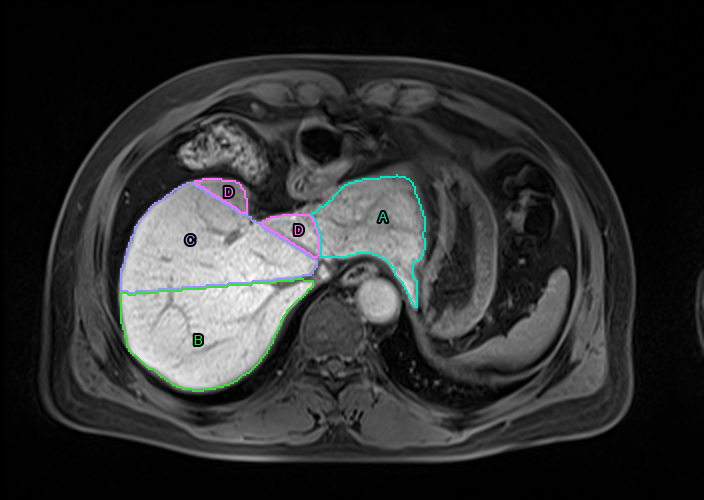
Liver MRI in the hepatobiliary phase after gadoxetic acid, axial image, with lettered outlines.
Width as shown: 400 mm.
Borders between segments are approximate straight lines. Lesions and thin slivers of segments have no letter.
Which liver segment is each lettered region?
A: segment III
B: segment VII
C: segment VIII
D: segment IV